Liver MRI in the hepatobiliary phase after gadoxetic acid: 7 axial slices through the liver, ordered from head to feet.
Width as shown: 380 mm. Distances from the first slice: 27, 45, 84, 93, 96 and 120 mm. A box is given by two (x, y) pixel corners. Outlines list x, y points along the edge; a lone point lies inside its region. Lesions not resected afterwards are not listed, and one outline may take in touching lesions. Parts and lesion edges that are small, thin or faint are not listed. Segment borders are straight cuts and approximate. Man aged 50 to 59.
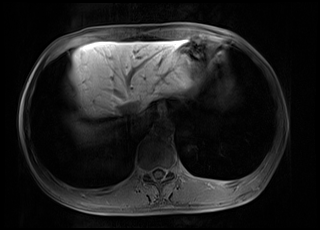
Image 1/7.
Seen here: segments II, IV, VII and VIII.
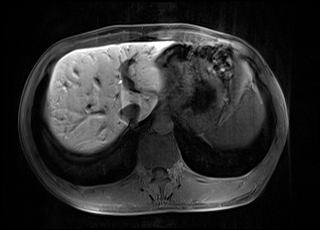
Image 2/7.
Seen here: segments I, III, IV, VII and VIII.
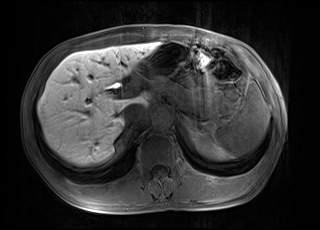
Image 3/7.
Seen here: segments I, III, IV, VII and VIII.
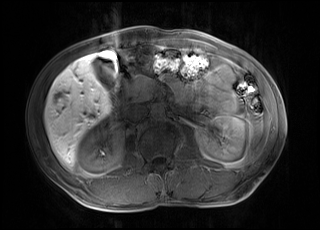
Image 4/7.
Seen here: segments V and VI. Hepatic lesion at (53, 91)-(71, 107), located in segment V, longest diameter 24 mm here.
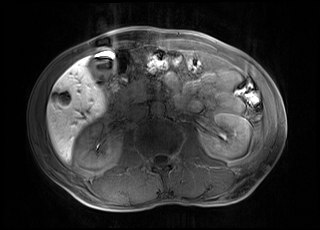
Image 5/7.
Seen here: segments V and VI. Hepatic lesion at (51, 90)-(71, 109), lying in segment V, 28 mm across on this slice.
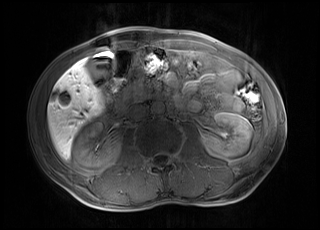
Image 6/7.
Seen here: segments V and VI. Hepatic lesion at (49, 88)-(71, 107), located in segment V, 28 mm across on this slice, hypointense to the surrounding liver.
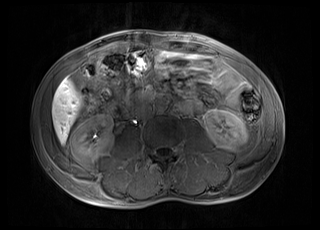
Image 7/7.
Seen here: the liver.
Impression: hepatic lesion in segment V, up to 28 mm across; later resected. Histology of the resected specimen: solitary necrotic nodules of the liver.